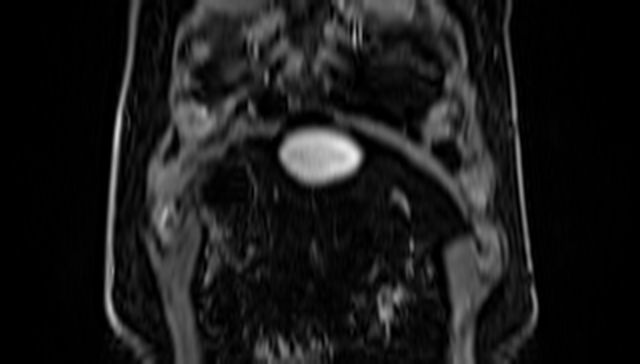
Liver MRI in the hepatobiliary phase after gadoxetic acid, coronal reformat.
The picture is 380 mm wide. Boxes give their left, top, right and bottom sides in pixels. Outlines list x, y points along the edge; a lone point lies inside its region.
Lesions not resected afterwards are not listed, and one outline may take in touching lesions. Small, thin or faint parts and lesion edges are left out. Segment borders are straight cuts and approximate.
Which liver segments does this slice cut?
Segments II and III.
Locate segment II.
Outline (319, 126) (328, 126) (330, 131) (340, 131) (341, 135) (343, 137) (347, 137) (347, 140) (346, 141) (285, 141) (284, 140) (284, 137) (294, 137) (296, 135) (297, 131) (317, 131).
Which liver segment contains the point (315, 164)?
Segment III.
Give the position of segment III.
Outline (281, 141) (348, 141) (361, 147) (365, 155) (353, 175) (344, 181) (337, 181) (334, 186) (303, 186) (284, 170) (278, 155).